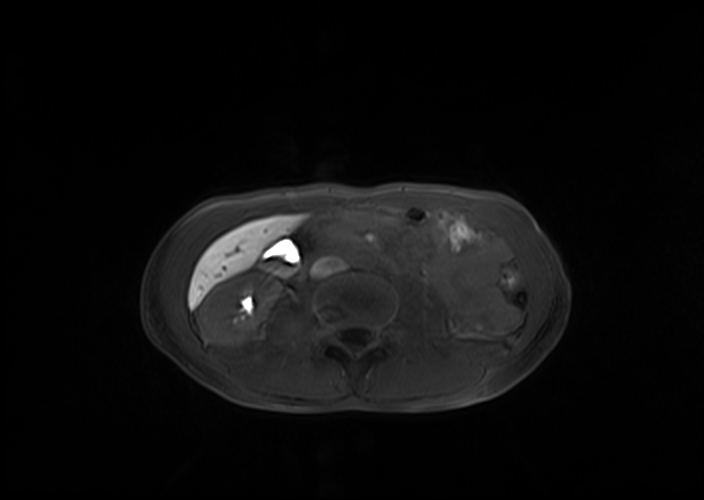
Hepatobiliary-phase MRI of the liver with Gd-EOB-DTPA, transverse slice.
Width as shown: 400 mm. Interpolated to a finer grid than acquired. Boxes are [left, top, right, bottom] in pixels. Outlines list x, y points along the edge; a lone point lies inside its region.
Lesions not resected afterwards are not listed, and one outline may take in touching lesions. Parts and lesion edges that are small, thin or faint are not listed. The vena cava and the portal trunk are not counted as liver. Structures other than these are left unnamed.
The liver occupies outline 294,214 309,216 309,219 270,243 249,267 220,279 193,311 188,309 192,274 200,258 220,236 248,222. Right paraspinal muscle group: (318, 380). The left paraspinal muscle group lies at (427, 374).